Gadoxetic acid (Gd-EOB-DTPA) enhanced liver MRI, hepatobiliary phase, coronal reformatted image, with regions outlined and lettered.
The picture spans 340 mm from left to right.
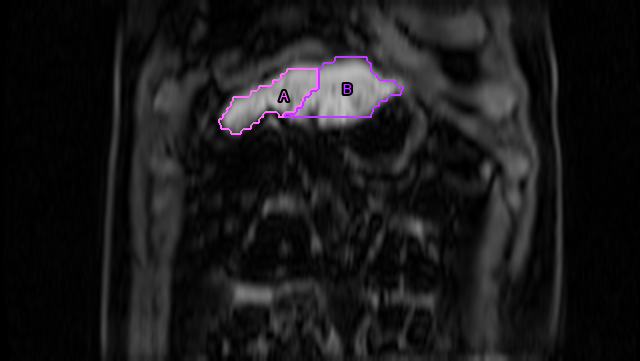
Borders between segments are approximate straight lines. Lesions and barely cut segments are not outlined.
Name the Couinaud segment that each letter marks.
A: segment IV (left medial section)
B: segment II (left lateral section, superior)